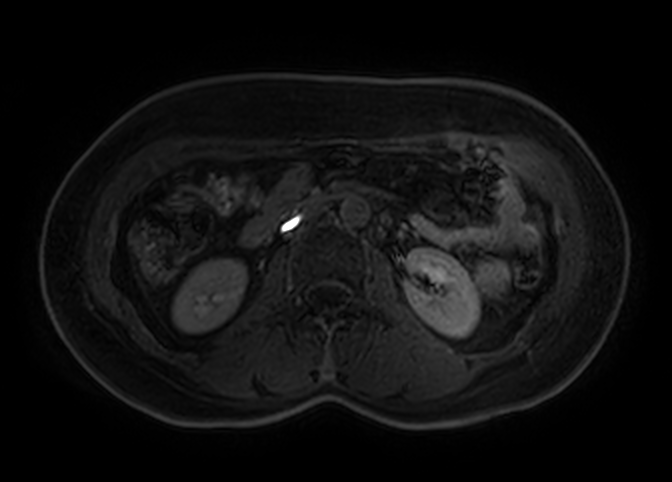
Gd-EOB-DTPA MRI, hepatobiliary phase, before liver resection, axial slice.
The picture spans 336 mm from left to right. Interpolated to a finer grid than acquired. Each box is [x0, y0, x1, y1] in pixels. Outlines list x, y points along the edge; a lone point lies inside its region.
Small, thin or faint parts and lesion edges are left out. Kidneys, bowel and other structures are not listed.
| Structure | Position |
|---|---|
| right paraspinal musculature | outline 260,330 287,332 309,340 312,348 323,348 319,371 309,372 313,381 287,393 258,387 255,393 263,401 214,393 204,371 210,358 |
| left paraspinal musculature | outline 382,330 413,336 449,352 471,372 471,381 437,397 404,399 394,395 370,399 352,385 344,362 352,346 |